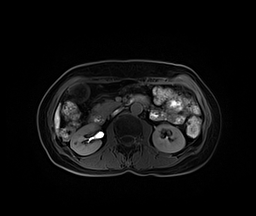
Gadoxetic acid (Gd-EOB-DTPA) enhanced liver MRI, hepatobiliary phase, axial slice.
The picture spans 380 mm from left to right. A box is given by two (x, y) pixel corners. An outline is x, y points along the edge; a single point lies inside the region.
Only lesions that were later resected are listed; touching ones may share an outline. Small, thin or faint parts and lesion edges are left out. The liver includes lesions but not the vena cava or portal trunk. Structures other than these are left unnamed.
Located structures:
- Liver: outline (56, 112) (58, 113) (58, 117) (59, 118) (59, 122) (58, 123) (58, 126) (57, 127) (56, 127) (56, 125) (55, 124) (55, 114) (56, 113)
- Right paraspinal muscle group (erector spinae): outline (111, 147) (114, 151) (115, 151) (117, 153) (120, 153) (124, 156) (124, 162) (119, 167) (117, 168) (113, 168) (112, 167) (91, 168) (81, 164) (80, 162) (81, 158) (98, 155) (101, 153) (103, 153)
- Left paraspinal muscle group (erector spinae): outline (144, 149) (147, 149) (149, 151) (152, 151) (164, 156) (174, 156) (177, 157) (177, 158) (174, 162) (166, 165) (137, 167) (131, 161) (131, 157) (134, 153) (136, 153) (138, 151) (142, 151)